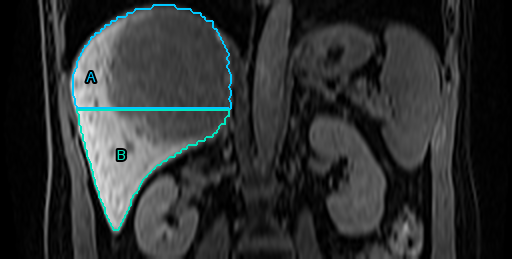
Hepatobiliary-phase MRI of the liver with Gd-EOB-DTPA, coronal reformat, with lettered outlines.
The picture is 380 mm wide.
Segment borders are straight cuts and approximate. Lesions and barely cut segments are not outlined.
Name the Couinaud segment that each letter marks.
A: Couinaud segment VII
B: Couinaud segment VI